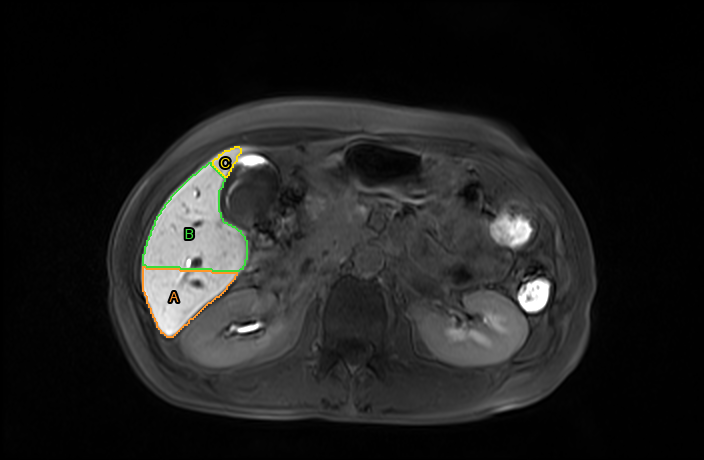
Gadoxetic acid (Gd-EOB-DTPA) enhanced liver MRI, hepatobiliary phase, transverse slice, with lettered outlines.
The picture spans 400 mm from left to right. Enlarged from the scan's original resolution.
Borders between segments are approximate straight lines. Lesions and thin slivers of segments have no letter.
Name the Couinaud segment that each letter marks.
A: S6
B: S5
C: S4